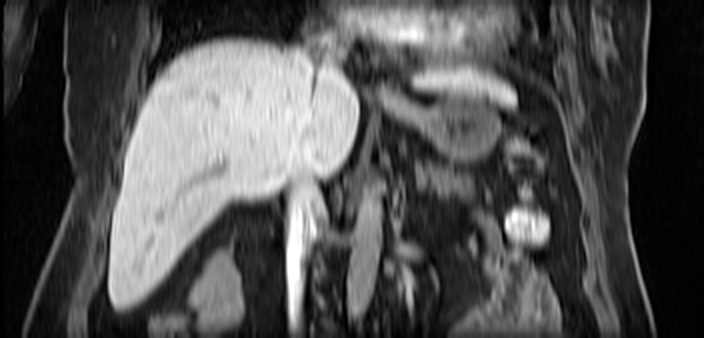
Gadoxetic acid (Gd-EOB-DTPA) enhanced liver MRI, hepatobiliary phase, coronal reformat.
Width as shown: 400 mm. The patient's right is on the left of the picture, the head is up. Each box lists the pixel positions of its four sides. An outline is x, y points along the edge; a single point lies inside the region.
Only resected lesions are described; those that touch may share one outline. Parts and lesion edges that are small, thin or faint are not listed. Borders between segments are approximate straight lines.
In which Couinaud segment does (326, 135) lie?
Segment 1.
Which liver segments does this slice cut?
Segments 1, 2, 5, 6 and 8.
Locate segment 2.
Outline (429, 69) (472, 69) (475, 74) (492, 74) (495, 79) (506, 79) (515, 91) (517, 104) (497, 105) (486, 94) (437, 94) (434, 89) (417, 89) (412, 83) (414, 75) (426, 74).
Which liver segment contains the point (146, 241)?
Segment 6.
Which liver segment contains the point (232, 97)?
Segment 8.